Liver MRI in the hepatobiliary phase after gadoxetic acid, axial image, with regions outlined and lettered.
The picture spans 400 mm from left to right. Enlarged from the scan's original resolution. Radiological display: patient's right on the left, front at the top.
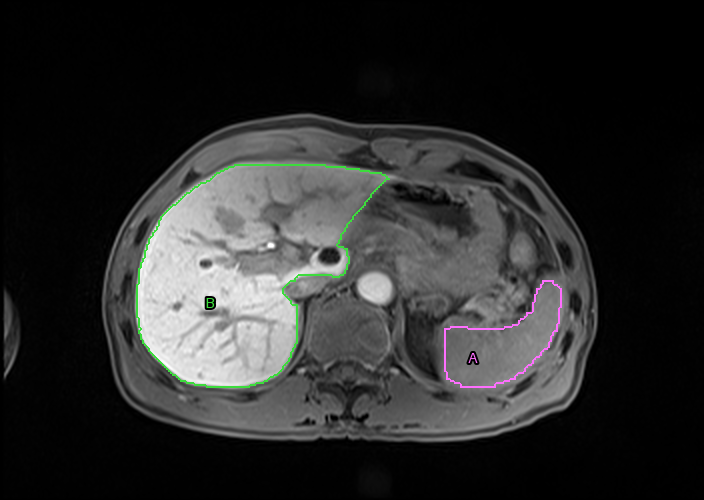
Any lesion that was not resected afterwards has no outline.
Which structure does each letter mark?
A: spleen
B: liver